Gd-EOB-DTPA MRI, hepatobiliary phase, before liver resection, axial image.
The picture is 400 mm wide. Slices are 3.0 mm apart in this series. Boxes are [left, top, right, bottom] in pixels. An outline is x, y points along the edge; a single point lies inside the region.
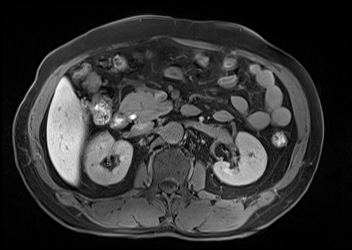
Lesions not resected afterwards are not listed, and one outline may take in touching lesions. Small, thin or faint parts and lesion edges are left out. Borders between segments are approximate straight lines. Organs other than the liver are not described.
Segment V lies at [47, 77, 83, 147]. Segment VI lies at [48, 147, 79, 185].